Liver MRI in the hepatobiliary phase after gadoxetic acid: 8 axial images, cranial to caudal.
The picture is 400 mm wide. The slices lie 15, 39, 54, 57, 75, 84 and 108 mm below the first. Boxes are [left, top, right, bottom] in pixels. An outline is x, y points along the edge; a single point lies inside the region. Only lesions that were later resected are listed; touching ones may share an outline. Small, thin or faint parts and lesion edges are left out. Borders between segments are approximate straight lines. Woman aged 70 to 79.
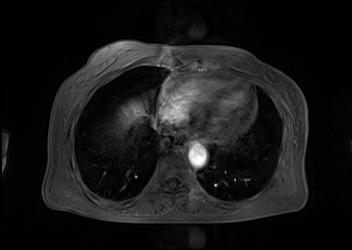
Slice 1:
Cuts S8.
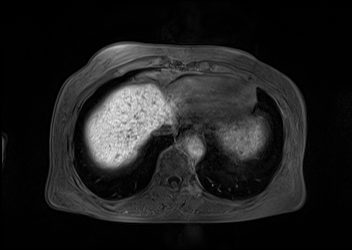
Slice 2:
Cuts S2, S4, S7 and S8.
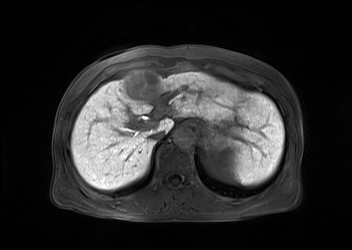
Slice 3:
Cuts S1, S3, S4, S5 and S6. Focal liver lesion at [123, 71, 162, 104], located in S4, 48 mm across on this slice, hypointense to the surrounding liver.
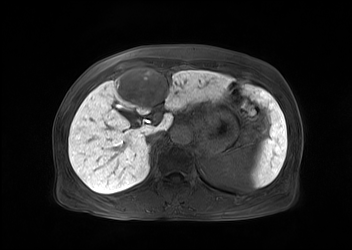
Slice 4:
Cuts S1, S3, S4, S5 and S6. Focal liver lesion at [115, 67, 166, 107], lying in S4, measuring 60 mm on this slice, darker than the surrounding parenchyma.
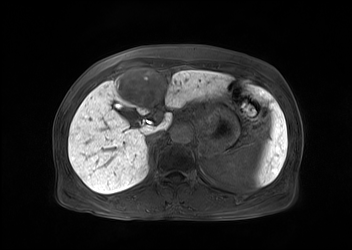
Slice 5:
Cuts S1, S3, S4, S5 and S6. Focal liver lesion at [115, 68, 167, 107], in S4, 61 mm across on this slice, hypointense to the surrounding liver.
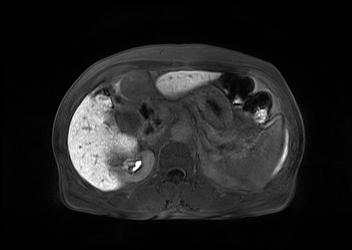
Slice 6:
Cuts the liver. Focal liver lesion at [115, 70, 148, 101], 40 mm across on this slice.
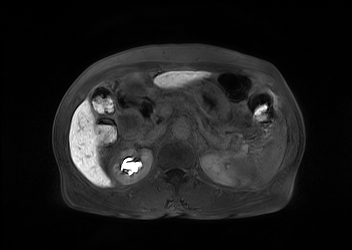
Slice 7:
Cuts S3, S5 and S6.
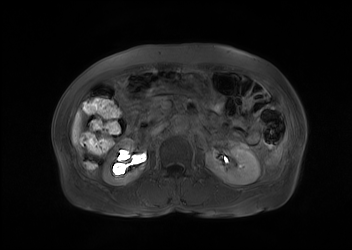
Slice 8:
Cuts the liver.
Overall: focal liver lesion in S4, up to 62 mm across; later resected. Histology of the resected specimen: hepatocellular carcinoma. Non-tumoral liver on pathology: fibrosis or cirrhosis.